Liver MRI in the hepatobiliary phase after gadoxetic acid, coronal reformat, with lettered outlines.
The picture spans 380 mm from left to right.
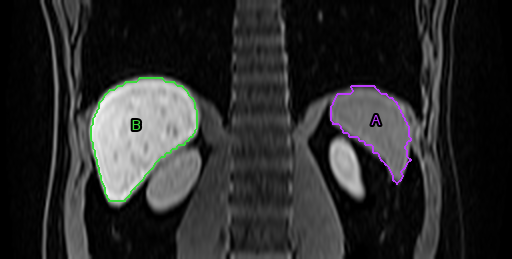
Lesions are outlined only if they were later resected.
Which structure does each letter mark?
A: spleen
B: liver